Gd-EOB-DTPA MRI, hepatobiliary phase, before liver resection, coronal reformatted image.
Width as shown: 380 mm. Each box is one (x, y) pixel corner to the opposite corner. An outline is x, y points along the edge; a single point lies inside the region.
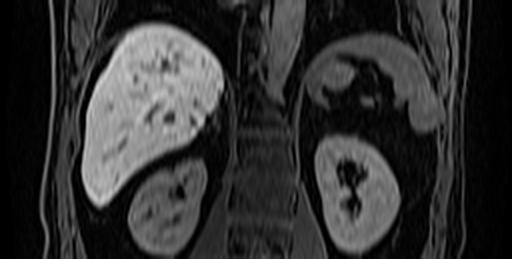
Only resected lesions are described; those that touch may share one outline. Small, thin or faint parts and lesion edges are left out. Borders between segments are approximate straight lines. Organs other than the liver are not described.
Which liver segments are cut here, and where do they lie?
Segment 5 lies at outline 87,113 146,113 150,121 162,125 173,138 185,138 185,144 180,149 166,149 137,169 107,205 98,209 84,189 80,160 86,152. Segment 6 is seen at outline 149,113 166,113 164,121 173,121 175,113 204,113 207,120 205,128 197,128 193,140 186,141 185,137 173,137 171,133 167,133 162,124 150,120. Segment 7 occupies outline 137,24 172,24 211,49 223,78 213,112 152,112 148,86 156,83 154,61 142,51 141,44 126,35. Segment 8 is seen at outline 123,32 128,40 132,40 135,45 141,45 141,51 147,53 153,61 155,83 147,86 151,94 151,112 88,112 94,86 106,65 110,63.
No lesion that was later resected is cut by this slice.